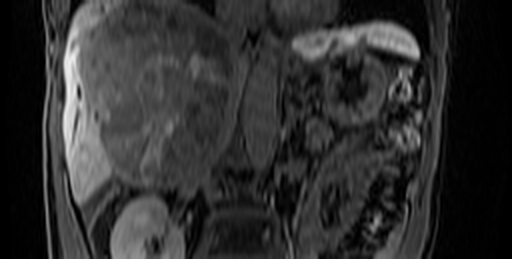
Preoperative liver MRI, hepatobiliary phase (gadoxetate), coronal reformatted image.
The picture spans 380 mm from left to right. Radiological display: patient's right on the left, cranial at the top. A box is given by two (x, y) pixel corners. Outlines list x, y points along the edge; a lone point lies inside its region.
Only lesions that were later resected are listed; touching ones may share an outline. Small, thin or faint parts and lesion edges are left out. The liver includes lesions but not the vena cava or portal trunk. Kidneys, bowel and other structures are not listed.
The liver is seen at (62, 0)-(247, 201) and (290, 20)-(419, 60). Hepatic lesion: (80, 0)-(237, 189), longest diameter 146 mm here, hypointense relative to the liver.